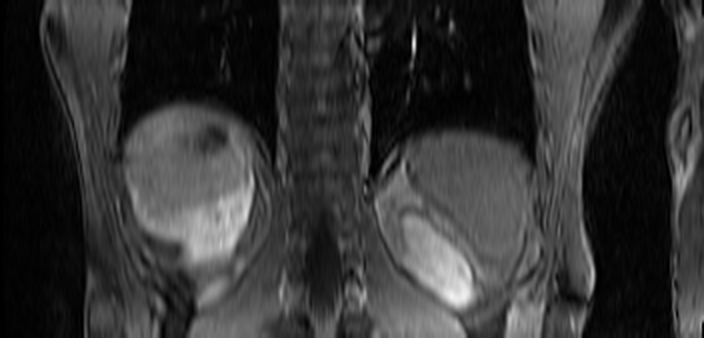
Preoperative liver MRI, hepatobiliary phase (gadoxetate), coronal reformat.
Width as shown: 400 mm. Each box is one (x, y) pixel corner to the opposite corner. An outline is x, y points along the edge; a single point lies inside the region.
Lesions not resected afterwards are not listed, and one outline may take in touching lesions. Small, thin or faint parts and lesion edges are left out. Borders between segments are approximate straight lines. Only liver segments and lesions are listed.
Segment VI occupies outline 249,200 245,230 237,239 231,257 209,258 206,263 185,263 188,254 180,252 178,247 171,247 162,237 153,237 150,231 145,231 132,209 134,201. Segment VII is seen at outline 169,106 230,111 236,121 243,122 251,141 261,149 249,165 255,188 249,191 248,200 134,200 136,191 126,178 128,138 153,111 166,111. The focal liver lesion is seen at outline 155,111 230,111 241,130 251,133 245,138 247,157 237,165 243,178 234,205 219,205 202,216 157,216 142,209 142,196 132,188 134,175 126,172 134,162 128,149 132,133, located in segment VII, extending into segment VI, longest diameter 75 mm here, hypointense to the surrounding liver.